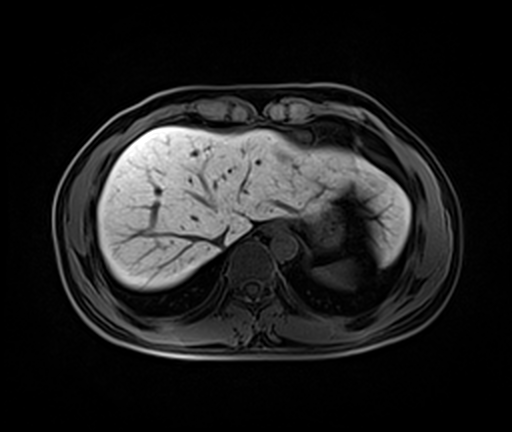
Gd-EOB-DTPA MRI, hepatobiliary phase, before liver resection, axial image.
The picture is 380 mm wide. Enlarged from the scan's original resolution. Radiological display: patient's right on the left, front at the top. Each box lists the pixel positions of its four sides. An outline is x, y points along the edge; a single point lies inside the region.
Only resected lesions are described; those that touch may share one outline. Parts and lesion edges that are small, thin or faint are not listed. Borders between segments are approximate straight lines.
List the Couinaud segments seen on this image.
Segments I, II, IV, VII and VIII.
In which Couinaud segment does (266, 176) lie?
Segment II.
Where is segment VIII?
Outline (128, 148) (141, 154) (188, 190) (223, 212) (227, 216) (227, 227) (213, 237) (100, 233) (96, 227) (98, 196) (110, 168).
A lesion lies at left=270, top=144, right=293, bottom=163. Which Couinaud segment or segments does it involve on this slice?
Segment II.
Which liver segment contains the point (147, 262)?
Segment VII.
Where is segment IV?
Outline (164, 126) (197, 126) (219, 130) (229, 217) (130, 147) (148, 132).